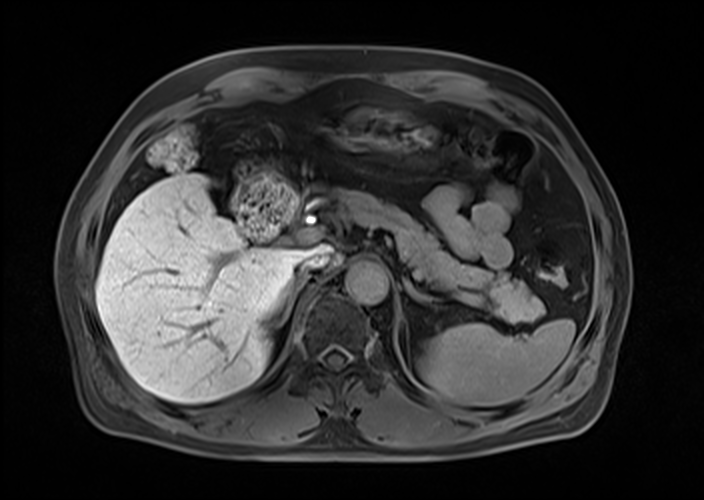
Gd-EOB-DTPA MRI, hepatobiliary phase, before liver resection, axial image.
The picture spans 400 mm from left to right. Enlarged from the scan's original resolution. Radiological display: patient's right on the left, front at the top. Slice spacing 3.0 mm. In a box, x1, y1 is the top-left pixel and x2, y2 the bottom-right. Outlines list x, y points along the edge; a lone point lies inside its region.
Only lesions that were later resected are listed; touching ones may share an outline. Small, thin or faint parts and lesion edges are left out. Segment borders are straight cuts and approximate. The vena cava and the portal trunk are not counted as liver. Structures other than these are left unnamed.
{"liver": "outline 176,174 205,174 213,211 220,218 229,220 248,246 268,250 311,250 320,244 333,246 333,253 295,262 293,281 285,284 285,303 269,319 259,322 267,340 267,363 259,379 221,399 201,403 176,403 142,389 118,359 96,307 96,276 116,222 126,206 144,190", "spleen": "outline 556,320 575,324 565,355 539,383 511,399 452,397 420,375 420,364 430,353 432,340 452,328 483,324 510,342 527,342 534,332"}